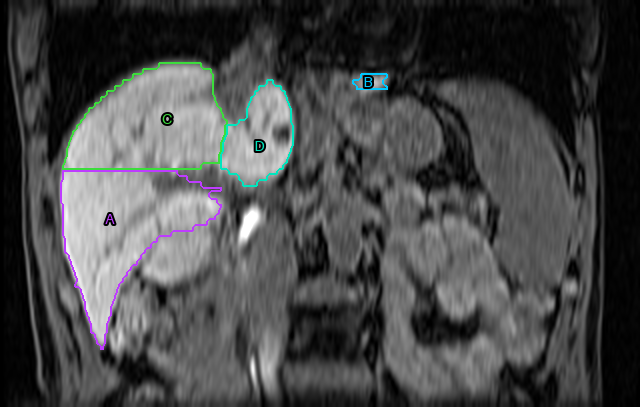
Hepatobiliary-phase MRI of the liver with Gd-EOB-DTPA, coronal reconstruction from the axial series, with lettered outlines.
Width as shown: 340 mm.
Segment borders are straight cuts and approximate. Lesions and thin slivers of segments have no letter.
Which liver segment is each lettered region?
A: S5
B: S2
C: S8
D: S1